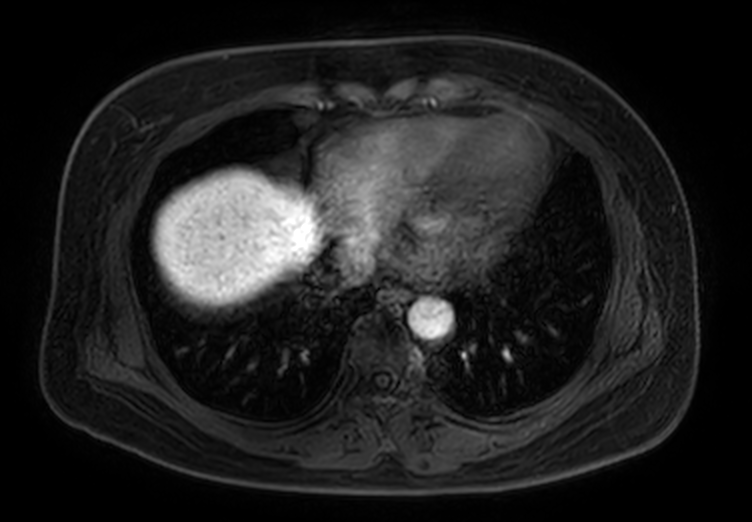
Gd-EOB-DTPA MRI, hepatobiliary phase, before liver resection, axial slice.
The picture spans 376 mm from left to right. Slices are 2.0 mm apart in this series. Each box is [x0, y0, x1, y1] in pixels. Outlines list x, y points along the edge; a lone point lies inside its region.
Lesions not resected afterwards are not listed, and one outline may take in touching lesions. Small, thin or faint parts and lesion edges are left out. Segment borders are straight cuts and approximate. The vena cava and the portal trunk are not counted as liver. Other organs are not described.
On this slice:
- Liver: outline 238,170 259,174 268,182 299,194 311,208 315,243 303,261 272,277 257,291 231,303 202,303 184,295 162,267 154,245 156,222 162,208 180,190 214,174